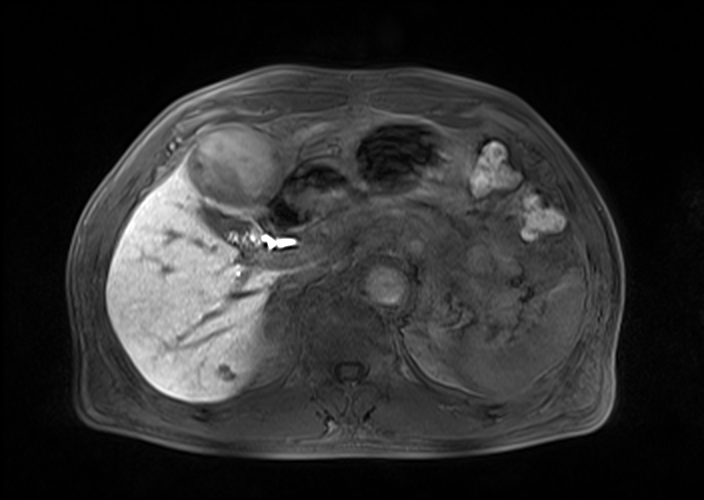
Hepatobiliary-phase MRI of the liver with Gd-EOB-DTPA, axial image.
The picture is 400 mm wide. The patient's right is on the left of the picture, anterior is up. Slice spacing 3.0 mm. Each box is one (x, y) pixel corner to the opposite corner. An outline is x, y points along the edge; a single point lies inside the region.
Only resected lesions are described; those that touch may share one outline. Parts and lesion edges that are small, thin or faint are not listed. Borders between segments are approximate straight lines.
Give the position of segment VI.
Outline 268,286 259,308 251,369 245,381 221,399 188,401 160,391 140,373 116,333.
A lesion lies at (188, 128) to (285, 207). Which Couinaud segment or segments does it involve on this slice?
Segment IV.
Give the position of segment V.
Outline 156,188 197,210 203,225 233,248 233,259 242,274 271,274 271,283 255,291 116,331 106,301 110,264 132,214.
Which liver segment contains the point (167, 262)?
Segment V.
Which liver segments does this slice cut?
Segments IV, V and VI.
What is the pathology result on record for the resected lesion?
Hepatocellular carcinoma.